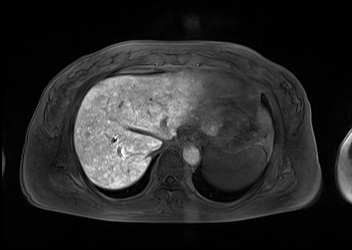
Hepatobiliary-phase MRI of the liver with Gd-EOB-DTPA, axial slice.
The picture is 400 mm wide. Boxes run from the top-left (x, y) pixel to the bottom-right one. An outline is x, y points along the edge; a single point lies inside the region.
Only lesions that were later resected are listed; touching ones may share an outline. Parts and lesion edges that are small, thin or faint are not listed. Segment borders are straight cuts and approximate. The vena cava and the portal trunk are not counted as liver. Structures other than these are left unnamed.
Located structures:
- Liver: outline 174,70 194,73 211,85 216,93 214,104 194,121 183,123 176,130 176,134 173,138 163,138 161,145 149,153 151,157 150,162 142,176 136,182 119,189 107,189 96,185 87,176 74,147 74,124 82,99 95,84 109,77 122,74 152,76 161,72 and point (211, 128)
- Spleen: outline 252,147 260,147 263,150 263,161 261,162 259,169 252,175 250,179 238,184 223,184 214,181 211,175 211,163 217,163 221,159 231,158 232,156 251,149
No lesion that was later resected is cut by this slice.